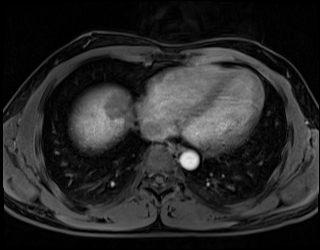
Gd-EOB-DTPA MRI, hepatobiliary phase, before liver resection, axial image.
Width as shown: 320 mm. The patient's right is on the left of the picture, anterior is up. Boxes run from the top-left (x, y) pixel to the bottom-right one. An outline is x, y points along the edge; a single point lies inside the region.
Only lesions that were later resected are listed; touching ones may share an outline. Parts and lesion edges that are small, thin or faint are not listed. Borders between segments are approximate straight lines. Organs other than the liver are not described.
{"segment VII": "outline 85,138 108,138 108,139 101,143 92,144 85,142 84,141", "segment VIII": "outline 105,90 118,90 117,93 124,100 128,101 128,104 131,107 130,114 127,117 122,118 121,129 116,134 109,137 83,138 77,133 75,128 75,119 79,108 86,97", "liver lesion": "outline 117,90 124,92 130,98 131,110 127,117 116,117 110,121 105,114 103,104 106,98; in segment VIII; measuring 33 mm on this slice; hypointense to the surrounding liver"}